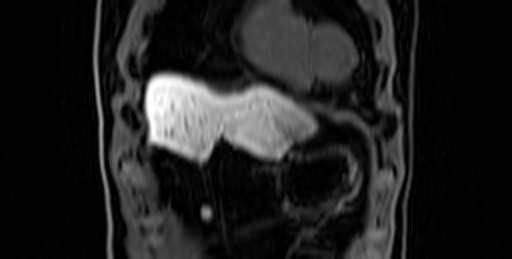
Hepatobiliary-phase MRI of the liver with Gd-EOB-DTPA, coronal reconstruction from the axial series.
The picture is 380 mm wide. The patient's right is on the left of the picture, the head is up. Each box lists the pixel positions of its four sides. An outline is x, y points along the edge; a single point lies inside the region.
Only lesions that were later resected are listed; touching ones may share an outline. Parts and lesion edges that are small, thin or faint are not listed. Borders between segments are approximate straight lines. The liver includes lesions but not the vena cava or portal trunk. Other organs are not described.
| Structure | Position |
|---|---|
| liver | outline (161, 73) (210, 81) (209, 89) (224, 85) (231, 93) (272, 85) (283, 97) (292, 97) (292, 105) (314, 109) (319, 128) (308, 141) (292, 141) (280, 161) (257, 161) (221, 137) (215, 138) (208, 161) (187, 161) (150, 140) (146, 98) |
No lesion that was later resected is cut by this slice.